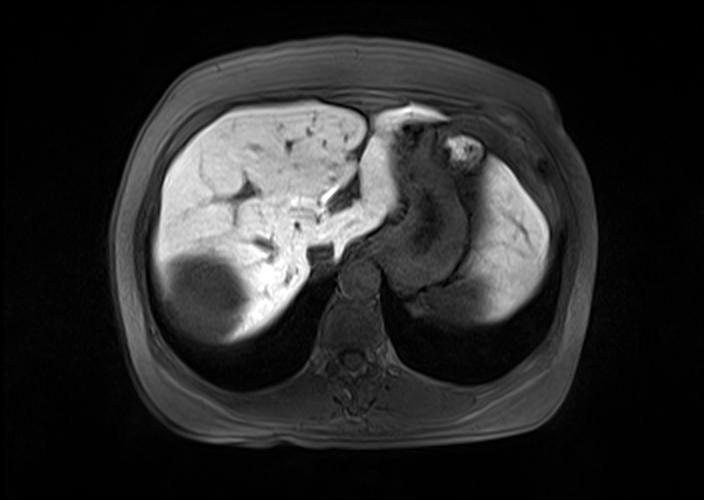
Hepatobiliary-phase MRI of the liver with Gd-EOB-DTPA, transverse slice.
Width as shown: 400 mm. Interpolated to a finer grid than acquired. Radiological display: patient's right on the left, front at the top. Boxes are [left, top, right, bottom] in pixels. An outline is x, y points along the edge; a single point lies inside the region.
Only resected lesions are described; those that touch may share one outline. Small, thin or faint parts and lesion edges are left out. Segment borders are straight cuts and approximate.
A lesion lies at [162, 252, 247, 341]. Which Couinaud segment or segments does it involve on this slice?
Segment 7.
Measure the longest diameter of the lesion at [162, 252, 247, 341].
About 56 mm.
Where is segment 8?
Outline 242,108 251,108 319,234 321,241 307,246 305,259 160,203 162,180 188,142 214,120.
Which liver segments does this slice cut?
Segments 1, 3, 4, 7 and 8.
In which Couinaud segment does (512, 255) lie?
Segment 3.